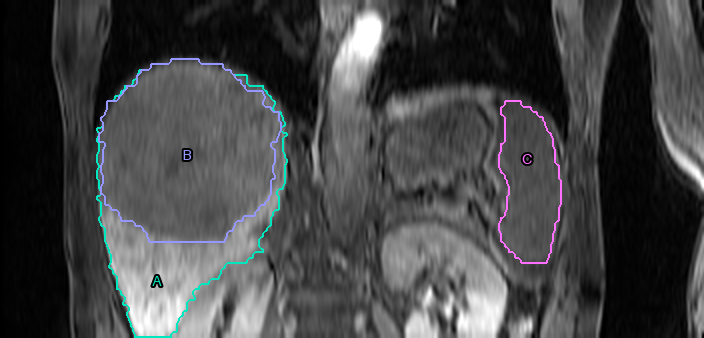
Gadoxetic acid (Gd-EOB-DTPA) enhanced liver MRI, hepatobiliary phase, coronal reformat, with regions outlined and lettered.
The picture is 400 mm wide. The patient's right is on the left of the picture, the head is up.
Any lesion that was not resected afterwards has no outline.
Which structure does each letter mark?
A: liver
B: lesion (later resected)
C: spleen